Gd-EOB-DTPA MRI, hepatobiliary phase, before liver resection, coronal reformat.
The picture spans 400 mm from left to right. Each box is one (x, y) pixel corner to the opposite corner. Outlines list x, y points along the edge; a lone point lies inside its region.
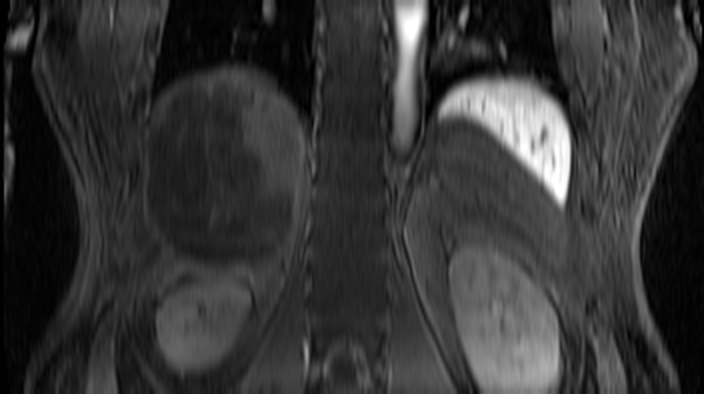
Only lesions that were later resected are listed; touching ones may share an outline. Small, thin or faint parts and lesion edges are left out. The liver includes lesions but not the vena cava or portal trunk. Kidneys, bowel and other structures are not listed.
{"liver": "box (136, 68) to (307, 282) and outline 467,80 532,80 535,86 548,92 551,99 557,100 561,115 567,118 571,130 571,177 564,208 542,189 534,173 527,171 508,147 494,140 490,128 481,128 478,122 465,122 462,116 438,115 440,100 455,86 464,86", "spleen": "outline 437,142 441,148 449,142 492,142 503,160 512,160 525,179 540,185 563,210 561,250 567,263 551,264 528,233 514,221 503,221 494,208 455,202 434,170 444,158 436,152", "focal liver lesion": "(142, 80) to (305, 276); measuring 120 mm on this slice"}